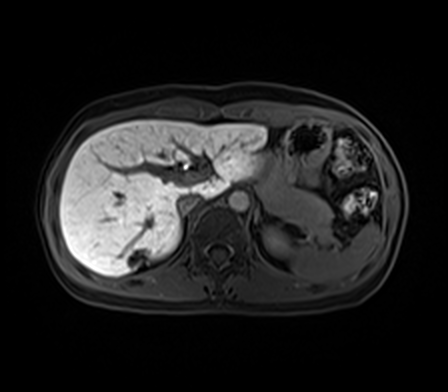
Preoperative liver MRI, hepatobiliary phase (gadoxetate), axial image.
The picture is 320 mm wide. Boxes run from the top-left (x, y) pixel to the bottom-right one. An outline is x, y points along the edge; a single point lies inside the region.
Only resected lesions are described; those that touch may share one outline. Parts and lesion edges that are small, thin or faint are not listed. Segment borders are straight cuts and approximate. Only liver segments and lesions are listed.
Couinaud segment I lies at (214, 186). Couinaud segment III is seen at (234, 148). Couinaud segment IV is seen at (179, 138). Couinaud segment V: (109, 162). Couinaud segment VI is seen at (111, 235). The focal liver lesion is seen at (126, 248) to (151, 269), lying in Couinaud segment VI, measuring 22 mm on this slice, hypointense relative to the liver.